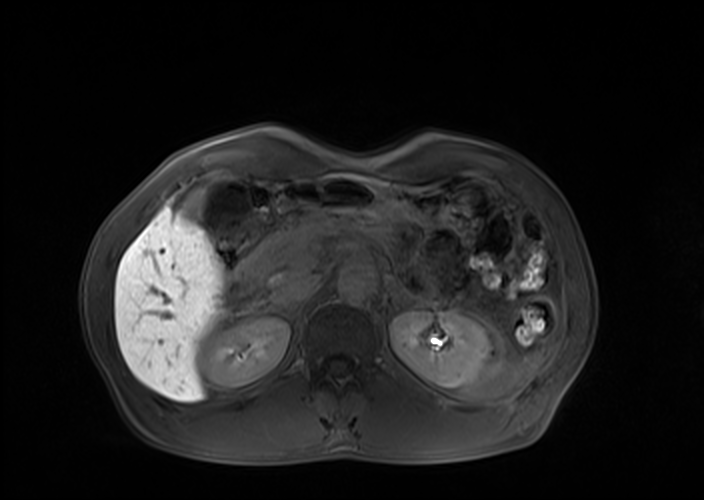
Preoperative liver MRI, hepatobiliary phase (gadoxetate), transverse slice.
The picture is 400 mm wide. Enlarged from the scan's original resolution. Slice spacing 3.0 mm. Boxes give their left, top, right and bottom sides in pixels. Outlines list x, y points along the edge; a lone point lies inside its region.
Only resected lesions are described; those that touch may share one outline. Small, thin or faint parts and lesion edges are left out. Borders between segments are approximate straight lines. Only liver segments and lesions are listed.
{"segment 5": "outline (164, 208) (169, 208) (174, 218) (199, 228) (211, 246) (221, 274) (221, 287) (215, 301) (167, 295) (116, 295) (116, 276) (126, 250)", "segment 6": "outline (116, 296) (167, 296) (215, 302) (211, 321) (197, 340) (193, 356) (201, 388) (199, 399) (172, 399) (134, 375) (122, 355) (116, 335)"}